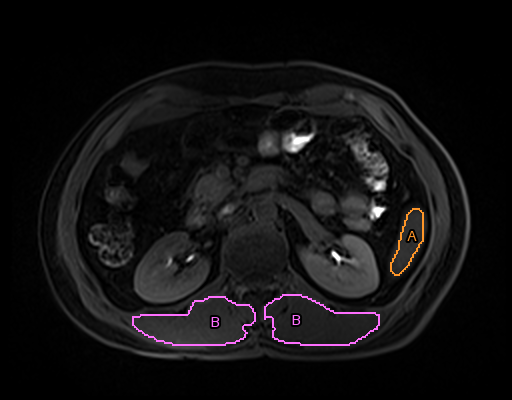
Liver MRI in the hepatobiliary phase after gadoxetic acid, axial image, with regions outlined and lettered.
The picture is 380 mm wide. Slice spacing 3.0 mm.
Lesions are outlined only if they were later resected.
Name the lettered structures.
A: spleen
B: back muscle group (paraspinal)